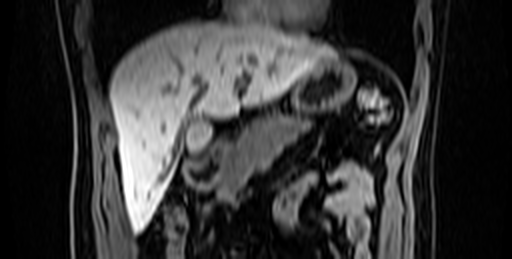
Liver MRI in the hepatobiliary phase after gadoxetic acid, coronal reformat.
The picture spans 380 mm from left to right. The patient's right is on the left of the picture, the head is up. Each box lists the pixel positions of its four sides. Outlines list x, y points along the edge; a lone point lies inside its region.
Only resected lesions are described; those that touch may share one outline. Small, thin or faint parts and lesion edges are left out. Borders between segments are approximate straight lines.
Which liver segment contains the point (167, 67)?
S8.
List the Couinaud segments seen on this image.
S2, S3, S4, S5 and S8.
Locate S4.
Outline (205, 24) (234, 24) (237, 29) (239, 63) (243, 69) (243, 76) (233, 82) (233, 91) (239, 108) (231, 116) (208, 116) (206, 112) (200, 112) (200, 98) (204, 95) (204, 69) (200, 57) (202, 29).
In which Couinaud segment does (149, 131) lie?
S5.
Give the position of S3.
Outline (248, 77) (297, 77) (297, 79) (293, 80) (289, 87) (285, 88) (278, 96) (273, 96) (270, 100) (263, 100) (261, 104) (242, 104) (248, 91).